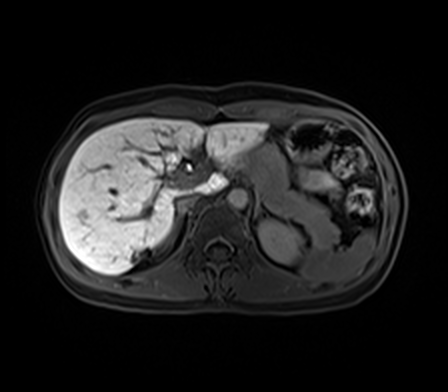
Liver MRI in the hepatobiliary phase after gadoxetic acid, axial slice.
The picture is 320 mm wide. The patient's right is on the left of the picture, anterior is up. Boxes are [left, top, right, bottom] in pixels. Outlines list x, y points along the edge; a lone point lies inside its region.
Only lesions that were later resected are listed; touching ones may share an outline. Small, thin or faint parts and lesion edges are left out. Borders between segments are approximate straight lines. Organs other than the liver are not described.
On this slice:
- Segment 1: outline 212,174 221,174 227,180 227,183 221,189 212,191 211,193 200,193 199,191 196,191 196,188 200,184 207,182 208,178
- Segment 3: outline 224,122 267,122 269,129 257,143 240,151 233,161 222,163 208,153 206,132 210,126
- Segment 4: outline 150,118 189,120 203,128 205,133 201,141 191,147 182,149 177,145 164,145 154,139 152,132 142,121
- Segment 5: outline 128,120 141,120 151,132 157,142 155,155 163,164 161,171 155,176 157,189 173,190 175,195 171,199 156,199 64,185 70,160 82,142 102,128
- Segment 6: outline 62,186 115,192 152,200 171,200 173,225 169,237 154,249 147,259 134,263 121,273 96,271 80,261 66,245 60,225
- Hepatic lesion: outline 142,246 147,246 151,250 151,255 147,259 142,259 139,263 134,263 132,265 130,263 130,254 132,253 132,250 137,250; lying in segment 6; measuring 18 mm on this slice; hypointense to the surrounding liver